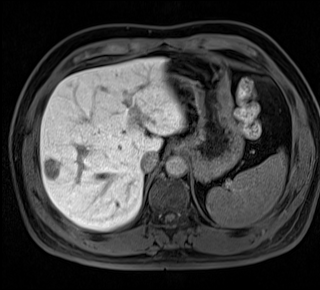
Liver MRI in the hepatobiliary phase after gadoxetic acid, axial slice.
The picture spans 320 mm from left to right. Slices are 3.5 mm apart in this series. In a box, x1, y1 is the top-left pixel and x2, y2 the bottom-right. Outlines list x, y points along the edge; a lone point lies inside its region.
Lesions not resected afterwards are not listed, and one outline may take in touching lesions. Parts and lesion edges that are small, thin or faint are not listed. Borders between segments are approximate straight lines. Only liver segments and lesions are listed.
On this slice:
- Segment I: outline 143,135 155,135 161,137 162,143 159,149 156,151 142,153 136,146 136,139
- Segment II: outline 144,58 164,59 162,67 164,82 171,92 182,115 182,126 169,134 160,135 142,125 124,63
- Segment IV: outline 122,63 135,102 134,121 144,130 144,134 135,139 135,146 143,154 141,158 53,93 57,85 70,75 89,69
- Segment VII: outline 136,168 140,168 142,173 142,192 139,207 129,220 108,229 95,229 76,223 54,204 47,192 47,190
- Segment VIII: outline 52,93 137,156 140,159 139,167 46,190 40,158 40,132 42,118
- Hepatic lesion: outline 47,156 49,157 52,156 56,160 58,159 62,163 62,165 59,169 59,175 54,180 48,180 44,174 43,162; lying in segment VIII; measuring 26 mm on this slice; hypointense relative to the liver